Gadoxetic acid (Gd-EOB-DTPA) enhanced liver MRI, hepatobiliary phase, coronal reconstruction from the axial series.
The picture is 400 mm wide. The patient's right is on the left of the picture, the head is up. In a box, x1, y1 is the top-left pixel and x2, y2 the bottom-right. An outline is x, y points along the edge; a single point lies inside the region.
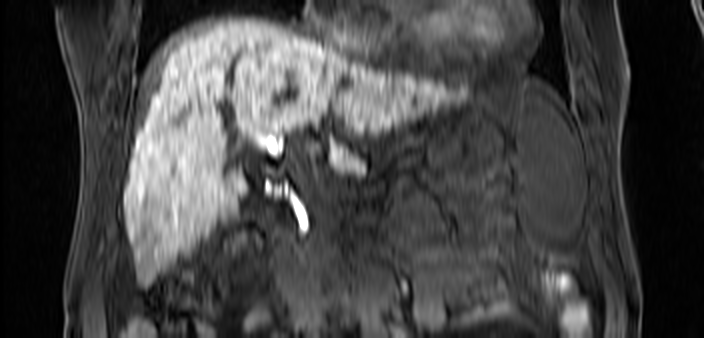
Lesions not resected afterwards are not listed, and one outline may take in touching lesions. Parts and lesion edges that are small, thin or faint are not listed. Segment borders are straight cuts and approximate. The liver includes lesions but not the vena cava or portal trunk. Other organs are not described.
The liver occupies outline 205,26 288,26 365,69 462,79 469,98 425,110 425,120 404,131 378,136 287,131 276,142 247,147 237,159 249,183 235,220 219,221 195,244 195,252 179,252 177,262 152,284 139,284 132,239 124,230 134,143 160,88 166,59 and box x1=326 y1=137 x2=367 y2=173. The spleen occupies x1=520 y1=95 x2=587 y2=237.
No lesion that was later resected is cut by this slice.